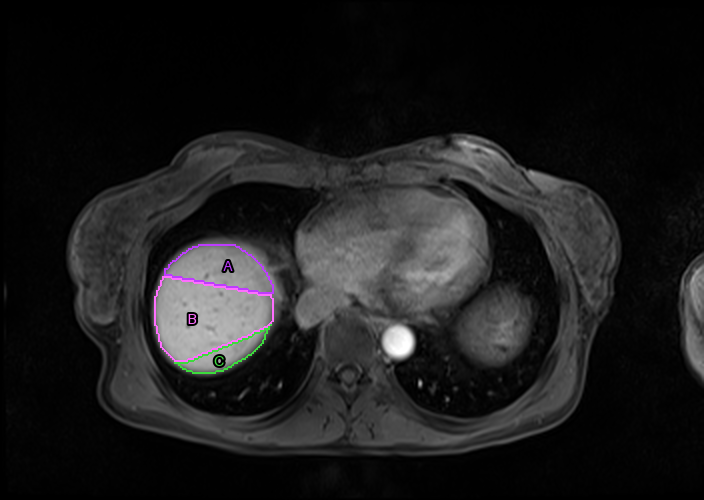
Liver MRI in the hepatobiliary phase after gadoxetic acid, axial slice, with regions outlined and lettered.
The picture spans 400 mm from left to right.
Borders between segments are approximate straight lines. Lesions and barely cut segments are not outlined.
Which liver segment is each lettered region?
A: S4
B: S8
C: S7